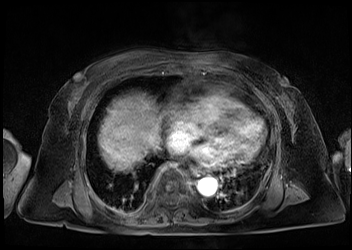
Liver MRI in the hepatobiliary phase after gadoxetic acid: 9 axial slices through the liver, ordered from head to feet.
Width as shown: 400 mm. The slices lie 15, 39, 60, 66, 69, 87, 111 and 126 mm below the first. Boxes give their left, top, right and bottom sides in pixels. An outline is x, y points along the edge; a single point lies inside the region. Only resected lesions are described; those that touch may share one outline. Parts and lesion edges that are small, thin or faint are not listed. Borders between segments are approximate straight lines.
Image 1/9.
Cuts segments IV, VII and VIII.
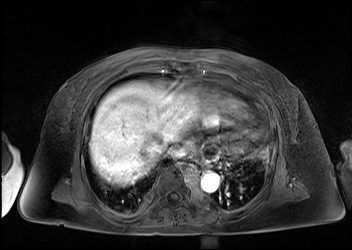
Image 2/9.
Cuts segments II, IV, VII and VIII.
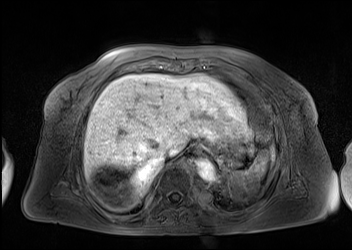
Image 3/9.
Cuts segments I, II, IV, VII and VIII. Hepatic lesion at left=88, top=163, right=138, bottom=208, in segment VII, 64 mm across on this slice, hypointense relative to the liver.
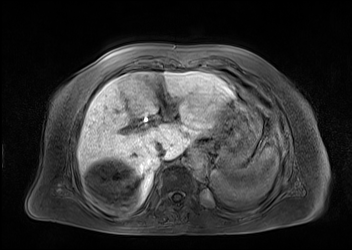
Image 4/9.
Cuts segments I, III, IV, VII and VIII. Hepatic lesion at left=83, top=158, right=140, bottom=214, lying in segment VII, 70 mm across on this slice, hypointense relative to the liver.
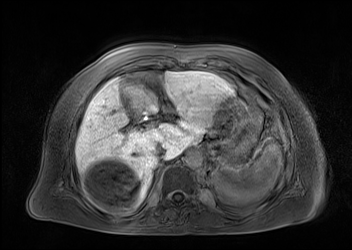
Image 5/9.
Cuts segments I, III, IV, V and VI. Hepatic lesion at left=83, top=158, right=140, bottom=212, in segment VI, 70 mm across on this slice, hypointense relative to the liver.
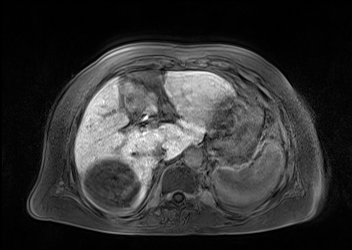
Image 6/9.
Cuts segments I, III, IV, V and VI. Hepatic lesion at left=82, top=158, right=141, bottom=212, lying in segment VI, 70 mm across on this slice, hypointense to the surrounding liver.
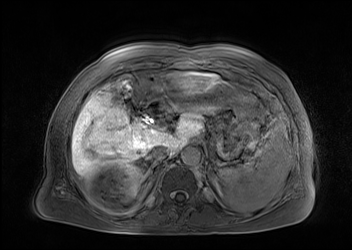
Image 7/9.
Cuts segments I, III, V and VI. Hepatic lesion at left=85, top=163, right=138, bottom=210, in segment VI, longest diameter 62 mm here, darker than the surrounding parenchyma.
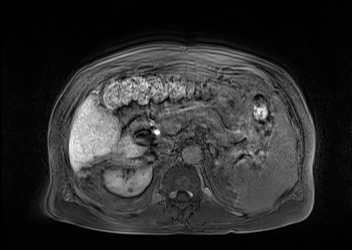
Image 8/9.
Cuts segments V and VI.
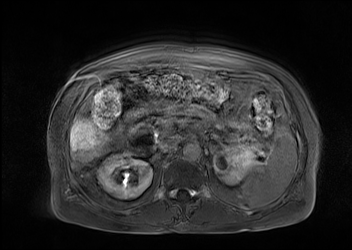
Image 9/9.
Cuts the liver.
Summary: hepatic lesion in segments VI and VII, up to 70 mm across; later resected. Pathology result on record: hepatocellular carcinoma following transcatheter arterial chemoembolization treatment. Pathology of the surrounding liver: fibrosis or cirrhosis.